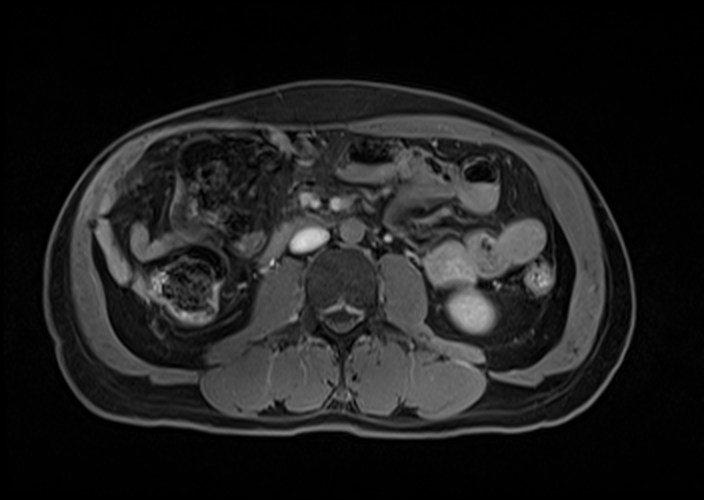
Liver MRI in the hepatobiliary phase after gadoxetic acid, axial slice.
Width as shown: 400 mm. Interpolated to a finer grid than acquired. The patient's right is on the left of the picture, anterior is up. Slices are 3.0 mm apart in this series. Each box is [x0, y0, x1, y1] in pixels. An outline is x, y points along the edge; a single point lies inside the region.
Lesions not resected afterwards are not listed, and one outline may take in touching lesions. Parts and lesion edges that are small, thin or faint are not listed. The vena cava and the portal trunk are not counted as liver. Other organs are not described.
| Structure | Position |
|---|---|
| right paraspinal musculature | [204, 336, 337, 415] |
| left paraspinal musculature | [346, 336, 483, 419] |